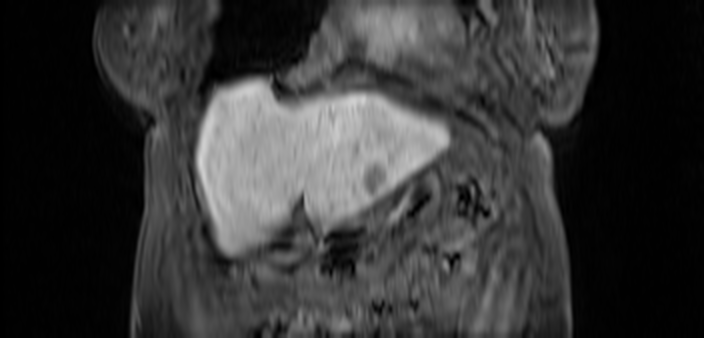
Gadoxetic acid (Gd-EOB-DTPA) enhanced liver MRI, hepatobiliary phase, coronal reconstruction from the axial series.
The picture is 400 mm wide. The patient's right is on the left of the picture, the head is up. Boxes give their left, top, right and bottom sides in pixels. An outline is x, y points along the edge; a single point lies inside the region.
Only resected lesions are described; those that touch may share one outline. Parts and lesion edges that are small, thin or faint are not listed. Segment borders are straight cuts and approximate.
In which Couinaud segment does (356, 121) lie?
Segment 2.
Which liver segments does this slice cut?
Segments 2, 3, 4 and 8.
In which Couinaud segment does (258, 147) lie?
Segment 4.
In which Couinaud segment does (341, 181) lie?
Segment 3.
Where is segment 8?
Outline (213, 95) (217, 95) (217, 104) (213, 112) (211, 125) (207, 128) (209, 138) (207, 143) (207, 163) (197, 163) (196, 154) (202, 146) (200, 133) (204, 125) (204, 117) (206, 121) (208, 120) (208, 107).
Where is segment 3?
left=304, top=147, right=435, bottom=221.